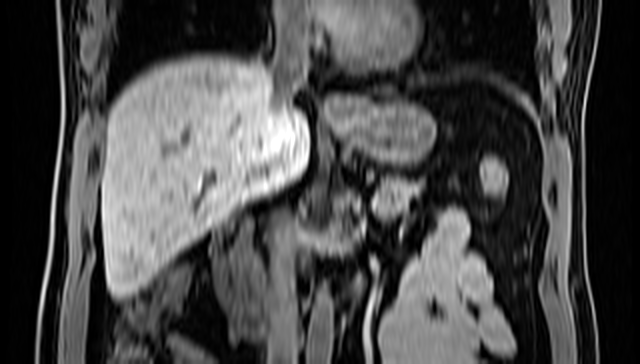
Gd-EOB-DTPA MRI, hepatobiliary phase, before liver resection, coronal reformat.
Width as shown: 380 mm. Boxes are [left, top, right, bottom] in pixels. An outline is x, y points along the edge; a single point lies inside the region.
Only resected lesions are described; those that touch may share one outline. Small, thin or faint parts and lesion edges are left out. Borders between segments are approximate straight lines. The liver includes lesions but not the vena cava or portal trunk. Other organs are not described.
{"liver": "outline 178,56 233,56 235,61 260,66 269,77 271,114 283,106 303,112 309,127 307,165 294,181 273,186 270,191 255,191 241,201 223,221 209,226 131,292 128,302 117,302 106,281 102,231 110,112 143,71 159,61 176,61"}
No lesion that was later resected is cut by this slice.